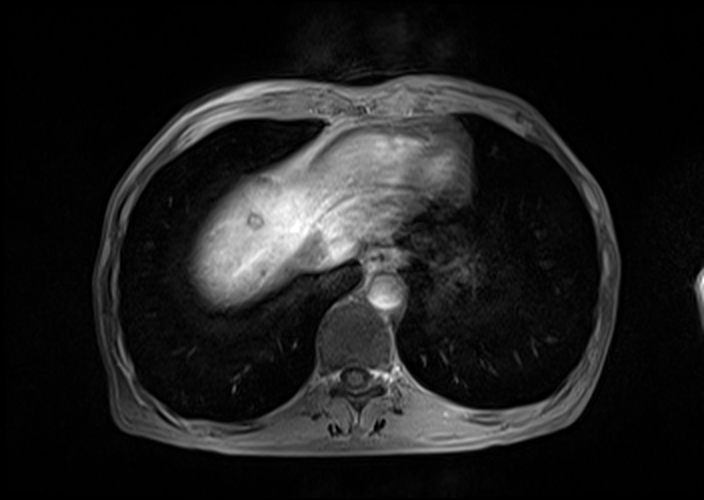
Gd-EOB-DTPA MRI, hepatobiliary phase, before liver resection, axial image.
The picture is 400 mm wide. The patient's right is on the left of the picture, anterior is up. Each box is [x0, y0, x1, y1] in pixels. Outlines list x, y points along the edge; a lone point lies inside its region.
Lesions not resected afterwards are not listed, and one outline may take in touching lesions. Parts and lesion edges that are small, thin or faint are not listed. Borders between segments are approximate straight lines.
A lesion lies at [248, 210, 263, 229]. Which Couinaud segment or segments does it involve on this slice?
Segment VIII.
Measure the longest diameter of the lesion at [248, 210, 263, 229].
About 12 mm.
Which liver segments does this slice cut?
Segments I, IV, VII and VIII.
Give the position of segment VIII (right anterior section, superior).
Outline 244,188 261,188 309,237 285,260 281,279 210,305 190,283 194,240 212,214 232,194.
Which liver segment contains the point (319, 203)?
Segment IV (left medial section).
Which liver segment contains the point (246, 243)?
Segment VIII (right anterior section, superior).
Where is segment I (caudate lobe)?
Outline 332,240 353,242 355,253 343,263 328,263 328,244.